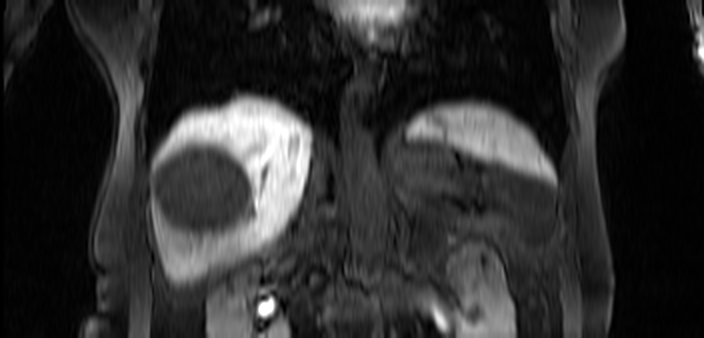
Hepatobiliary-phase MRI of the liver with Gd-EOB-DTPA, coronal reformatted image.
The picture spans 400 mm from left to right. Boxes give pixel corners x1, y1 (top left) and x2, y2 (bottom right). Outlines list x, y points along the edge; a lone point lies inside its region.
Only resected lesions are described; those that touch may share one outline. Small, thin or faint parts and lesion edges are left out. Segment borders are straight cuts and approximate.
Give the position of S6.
Outline 151,179 303,180 303,188 287,220 264,247 243,252 232,263 203,268 200,274 193,274 190,279 171,279 154,236.
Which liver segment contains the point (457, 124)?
S2.
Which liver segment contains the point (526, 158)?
S3.
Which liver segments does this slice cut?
S2, S3, S6 and S7.
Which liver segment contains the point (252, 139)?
S7.
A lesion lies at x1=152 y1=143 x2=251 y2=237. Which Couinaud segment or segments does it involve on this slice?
S6, partly also S7.
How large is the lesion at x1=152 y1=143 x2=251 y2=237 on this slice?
About 58 mm.